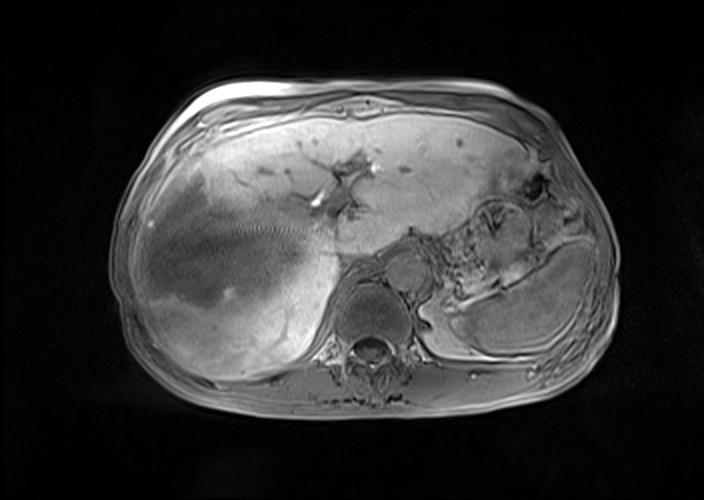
Liver MRI in the hepatobiliary phase after gadoxetic acid, axial image.
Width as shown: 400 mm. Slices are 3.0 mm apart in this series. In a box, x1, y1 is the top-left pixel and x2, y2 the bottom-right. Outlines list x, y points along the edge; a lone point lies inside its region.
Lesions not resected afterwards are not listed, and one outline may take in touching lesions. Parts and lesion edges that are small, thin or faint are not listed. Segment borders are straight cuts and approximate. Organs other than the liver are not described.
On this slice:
- Segment 1: outline 346,208 369,208 383,212 391,216 405,233 397,241 371,255 344,253 340,251 340,242 332,220
- Segment 2: outline 388,112 437,114 491,128 525,150 523,163 496,177 453,229 443,233 419,229 406,231 391,215 366,205 366,178 370,170 364,161 362,120
- Segment 4: outline 310,116 355,118 361,120 363,130 363,157 354,149 330,163 327,166 329,183 317,193 308,193 240,135 270,124
- Segment 7: outline 332,260 339,262 339,277 313,341 299,357 263,373 216,379 186,367 156,341 140,309 140,306 166,296
- Segment 8: outline 238,134 307,192 292,191 285,198 288,204 331,218 339,242 337,259 182,291 140,305 132,279 130,254 148,206 182,162 208,146
- Lesion: outline 190,160 213,178 216,188 293,216 299,222 297,233 305,248 305,257 293,270 281,299 267,310 253,333 201,357 180,353 156,339 138,301 134,279 134,252 144,222 178,168; in segment 8, partly also segment 7; 113 mm across on this slice; hypointense relative to the liver